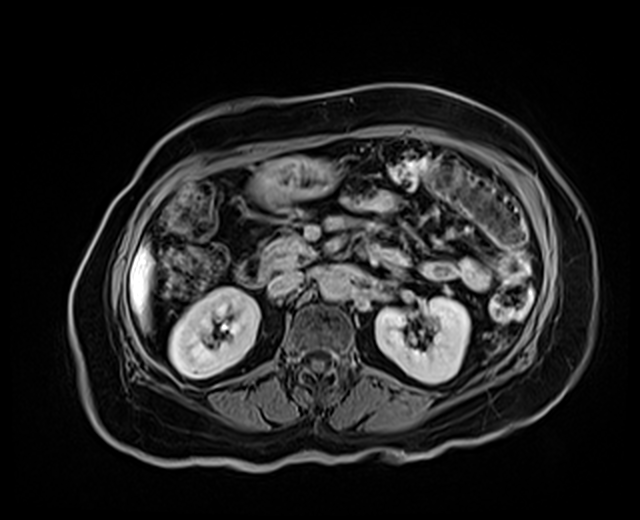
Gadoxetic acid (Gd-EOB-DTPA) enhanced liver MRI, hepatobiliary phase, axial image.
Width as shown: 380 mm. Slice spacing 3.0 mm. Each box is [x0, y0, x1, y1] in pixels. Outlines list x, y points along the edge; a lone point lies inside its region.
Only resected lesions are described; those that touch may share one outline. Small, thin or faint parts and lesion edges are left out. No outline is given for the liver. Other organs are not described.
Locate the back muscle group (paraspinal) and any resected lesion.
The right back muscle group (paraspinal) is seen at [208, 380, 311, 429]. The left back muscle group (paraspinal) occupies [324, 380, 429, 431].